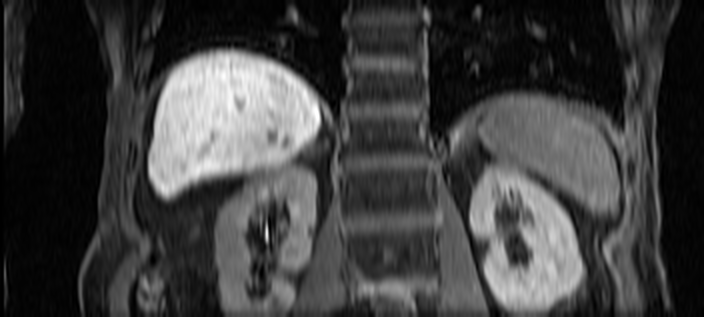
Gd-EOB-DTPA MRI, hepatobiliary phase, before liver resection, coronal reformat.
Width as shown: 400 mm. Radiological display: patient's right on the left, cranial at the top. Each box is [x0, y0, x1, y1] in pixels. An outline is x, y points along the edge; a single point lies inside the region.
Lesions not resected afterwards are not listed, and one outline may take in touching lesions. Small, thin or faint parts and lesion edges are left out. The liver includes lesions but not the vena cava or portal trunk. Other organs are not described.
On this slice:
- Liver: outline 220,48 233,48 235,53 258,53 270,63 282,63 291,74 296,74 317,101 319,125 315,135 284,163 271,163 268,168 243,168 240,173 213,173 210,179 185,184 175,194 160,194 150,178 148,159 162,91 177,63 185,63 195,53 218,53
- Spleen: outline 509,95 550,100 553,106 564,106 595,128 607,149 615,186 613,199 604,210 591,210 538,168 500,157 484,146 480,135 484,107 493,100 507,100